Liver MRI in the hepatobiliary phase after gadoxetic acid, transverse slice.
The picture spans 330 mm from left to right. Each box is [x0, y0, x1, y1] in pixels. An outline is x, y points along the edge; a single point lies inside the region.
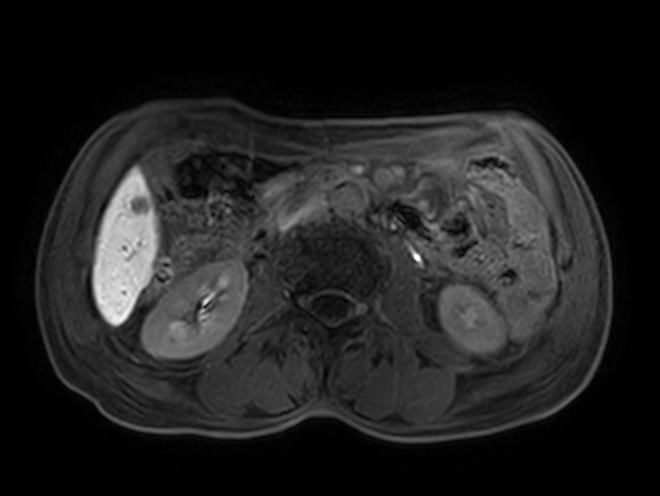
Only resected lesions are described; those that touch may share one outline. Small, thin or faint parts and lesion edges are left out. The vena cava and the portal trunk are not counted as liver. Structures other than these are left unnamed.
{"liver": "outline 132,170 139,172 151,200 155,249 149,279 139,290 133,307 123,321 112,323 96,301 94,266 104,216", "right paraspinal muscle group": "outline 254,336 263,338 261,355 280,370 290,350 309,350 313,377 299,395 287,394 287,409 270,411 250,401 239,417 218,415 198,395 198,382 212,366 239,356", "left paraspinal muscle group": "outline 356,350 369,354 372,370 384,360 407,354 417,360 420,368 447,372 455,384 453,401 443,413 427,421 410,421 401,413 377,419 358,413 356,400 342,383 344,362", "hepatic lesion": "outline 136,196 147,196 151,200 151,209 147,213 136,213 132,209 132,200; 11 mm across on this slice; hypointense relative to the liver"}